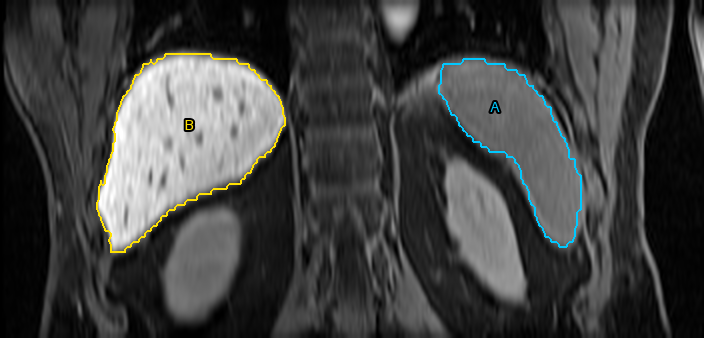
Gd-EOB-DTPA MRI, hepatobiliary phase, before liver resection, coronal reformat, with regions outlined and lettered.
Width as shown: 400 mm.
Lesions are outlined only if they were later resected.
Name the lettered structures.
A: spleen
B: liver